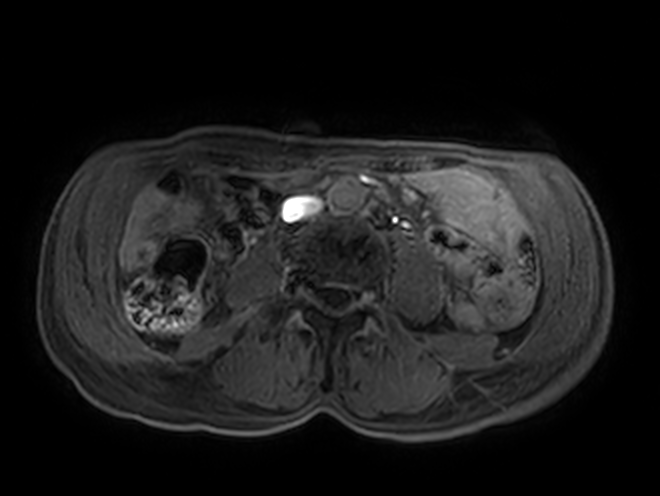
Hepatobiliary-phase MRI of the liver with Gd-EOB-DTPA, axial slice.
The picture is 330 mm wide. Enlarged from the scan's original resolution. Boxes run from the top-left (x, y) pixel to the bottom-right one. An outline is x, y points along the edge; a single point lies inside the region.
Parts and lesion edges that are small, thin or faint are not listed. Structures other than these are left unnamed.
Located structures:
- Right paraspinal musculature: outline 284,338 295,338 309,354 295,388 296,392 303,390 307,394 301,405 286,407 282,401 275,407 264,407 249,399 232,397 218,387 214,368 236,346
- Left paraspinal musculature: outline 366,342 381,344 384,356 393,356 400,342 417,348 420,360 429,356 441,368 447,380 445,391 413,411 380,409 375,415 364,413 352,403 360,384 350,367 350,348